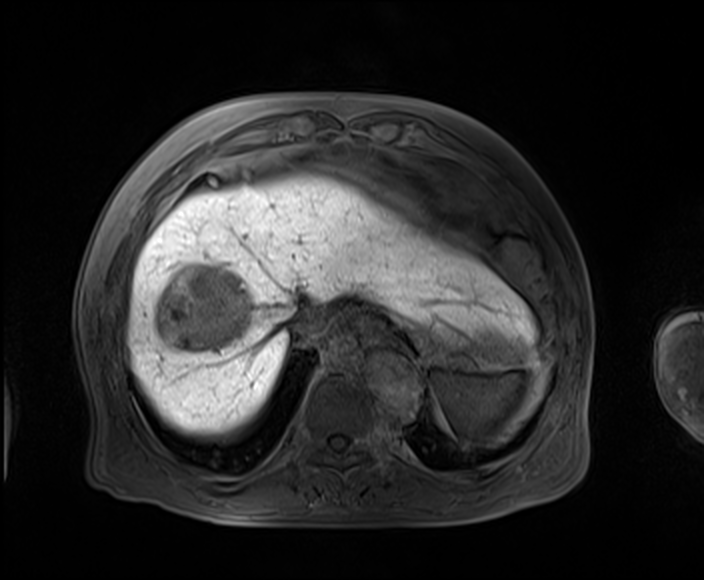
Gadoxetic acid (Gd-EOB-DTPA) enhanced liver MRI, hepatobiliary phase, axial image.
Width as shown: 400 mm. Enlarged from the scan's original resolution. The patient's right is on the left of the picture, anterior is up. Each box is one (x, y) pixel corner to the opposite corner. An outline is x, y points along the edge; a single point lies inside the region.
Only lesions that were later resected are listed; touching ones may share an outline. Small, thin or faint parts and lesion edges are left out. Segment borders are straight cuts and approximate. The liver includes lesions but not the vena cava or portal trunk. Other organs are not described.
The liver lies at outline 292,176 345,184 426,240 495,274 531,314 533,363 524,367 485,341 450,345 420,335 357,289 322,303 308,287 295,296 293,311 281,322 287,347 271,389 243,423 200,433 168,421 142,389 128,343 132,276 148,238 196,194 233,192. The spleen occupies (434, 376) to (517, 427). The lesion is seen at (154, 264) to (253, 353), located in segment VIII, measuring 60 mm on this slice, hypointense relative to the liver.